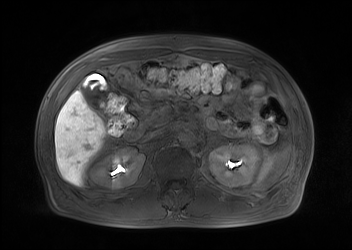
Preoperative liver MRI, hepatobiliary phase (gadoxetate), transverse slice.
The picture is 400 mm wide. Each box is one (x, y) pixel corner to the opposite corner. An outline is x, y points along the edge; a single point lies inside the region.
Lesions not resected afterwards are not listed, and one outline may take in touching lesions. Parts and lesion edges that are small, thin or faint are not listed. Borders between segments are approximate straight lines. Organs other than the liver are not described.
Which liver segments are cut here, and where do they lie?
Segment V occupies outline 75,92 79,92 81,94 89,109 101,120 104,134 96,151 57,159 55,145 55,127 57,118 65,103. Segment VI is seen at outline 92,152 95,152 86,162 81,174 81,183 79,185 67,180 62,175 57,162 58,159.
This slice passes through no resected lesion.